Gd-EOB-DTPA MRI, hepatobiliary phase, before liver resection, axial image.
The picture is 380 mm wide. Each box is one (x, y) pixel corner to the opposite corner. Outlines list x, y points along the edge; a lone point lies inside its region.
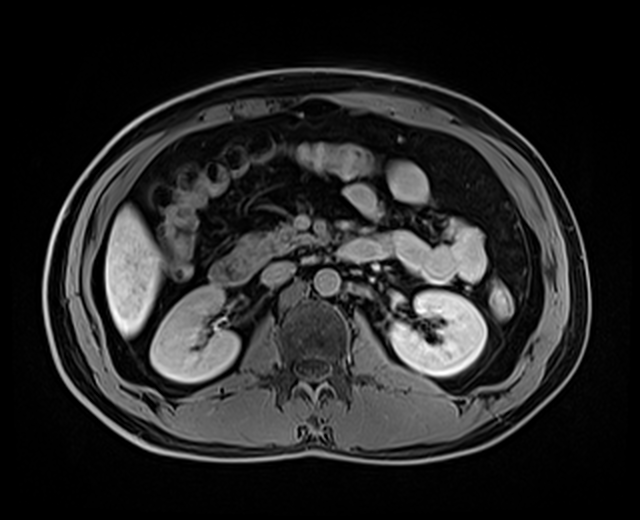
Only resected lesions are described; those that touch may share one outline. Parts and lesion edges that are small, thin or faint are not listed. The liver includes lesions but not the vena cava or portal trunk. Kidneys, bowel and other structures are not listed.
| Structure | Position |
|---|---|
| liver | (106, 208) to (159, 333) |
| right back muscle group (paraspinal) | (160, 390) to (311, 443) |
| left back muscle group (paraspinal) | (320, 386) to (461, 447) |